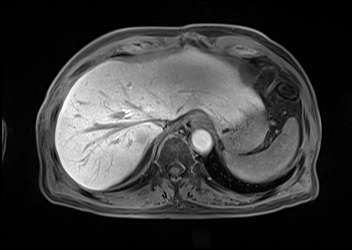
Hepatobiliary-phase MRI of the liver with Gd-EOB-DTPA, axial image.
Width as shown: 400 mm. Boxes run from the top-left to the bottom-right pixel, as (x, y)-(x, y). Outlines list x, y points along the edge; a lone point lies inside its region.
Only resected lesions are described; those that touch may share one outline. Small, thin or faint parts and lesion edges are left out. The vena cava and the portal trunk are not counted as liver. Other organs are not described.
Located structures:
- Liver: outline (188, 49) (233, 67) (241, 81) (253, 88) (261, 100) (261, 111) (234, 128) (221, 130) (216, 130) (208, 113) (198, 107) (174, 119) (162, 118) (156, 121) (160, 132) (142, 152) (136, 167) (121, 180) (97, 190) (78, 184) (62, 166) (54, 137) (61, 106) (75, 80) (108, 60) (147, 65)
- Spleen: outline (290, 118) (295, 119) (297, 123) (297, 142) (291, 158) (279, 171) (263, 179) (248, 179) (236, 174) (228, 166) (226, 155) (251, 156) (271, 147)
- Liver lesion: outline (140, 134) (143, 134) (144, 136) (147, 139) (146, 140) (146, 143) (143, 146) (142, 146) (137, 141) (138, 135) (139, 135); 15 mm across on this slice; hypointense to the surrounding liver